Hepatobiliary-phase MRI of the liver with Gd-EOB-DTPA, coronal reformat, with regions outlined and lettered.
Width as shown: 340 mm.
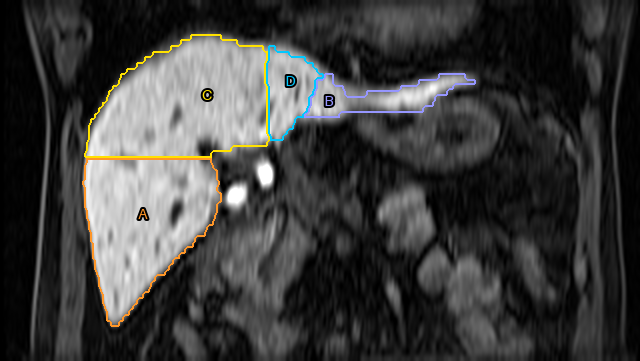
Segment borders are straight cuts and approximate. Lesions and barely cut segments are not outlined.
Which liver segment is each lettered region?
A: segment V (right anterior section, inferior)
B: segment II (left lateral section, superior)
C: segment VIII (right anterior section, superior)
D: segment IV (left medial section)